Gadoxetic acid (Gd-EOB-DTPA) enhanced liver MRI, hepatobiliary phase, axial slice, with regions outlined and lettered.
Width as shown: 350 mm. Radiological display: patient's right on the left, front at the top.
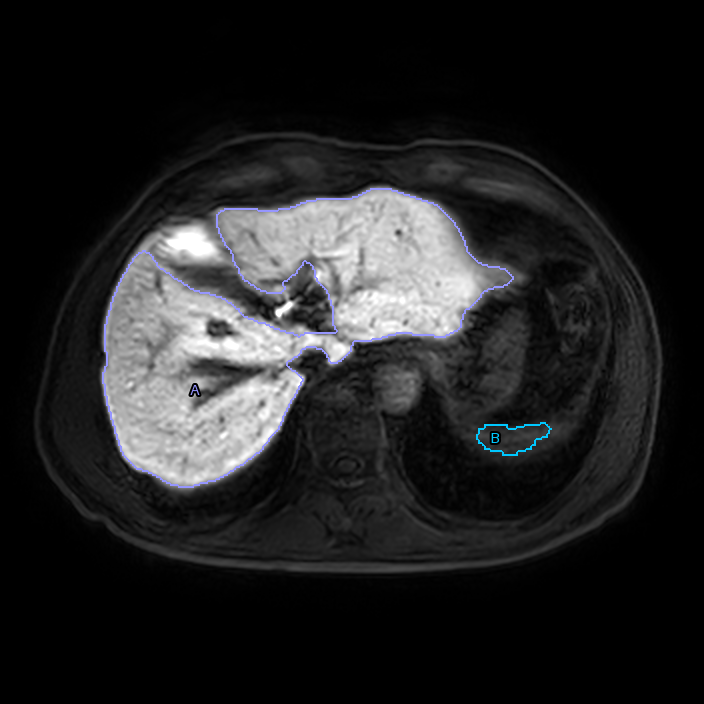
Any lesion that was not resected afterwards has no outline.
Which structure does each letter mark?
A: liver
B: spleen